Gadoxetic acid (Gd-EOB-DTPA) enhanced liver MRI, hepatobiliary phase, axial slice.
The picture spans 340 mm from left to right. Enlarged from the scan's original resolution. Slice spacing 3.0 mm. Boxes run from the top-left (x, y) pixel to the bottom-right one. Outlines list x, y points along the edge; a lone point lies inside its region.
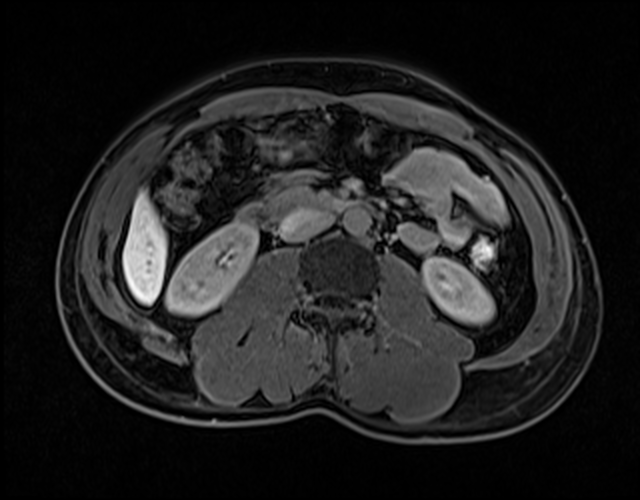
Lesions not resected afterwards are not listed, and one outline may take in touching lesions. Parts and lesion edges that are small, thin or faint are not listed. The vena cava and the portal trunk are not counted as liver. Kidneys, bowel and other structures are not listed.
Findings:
- Liver: (122, 196) to (165, 303)
- Right paraspinal muscle group (erector spinae): (196, 326) to (323, 403)
- Left paraspinal muscle group (erector spinae): (340, 330) to (459, 423)
No resected lesion lies on this slice.